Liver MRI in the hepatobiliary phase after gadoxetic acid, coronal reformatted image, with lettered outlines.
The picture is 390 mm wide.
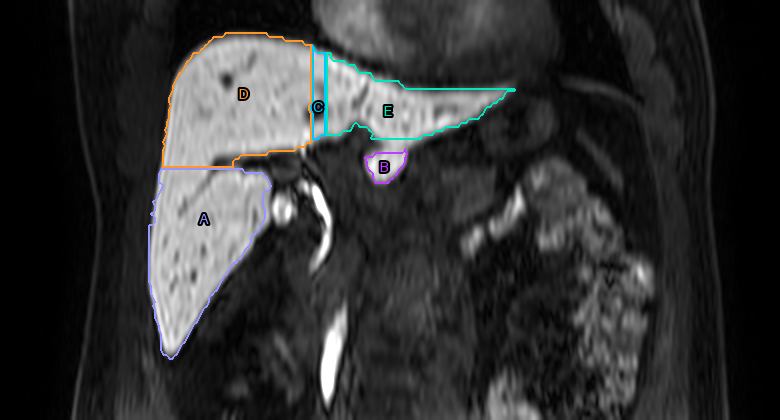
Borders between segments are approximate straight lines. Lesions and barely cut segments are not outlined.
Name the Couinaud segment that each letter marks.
A: segment V
B: segment I
C: segment IV
D: segment VIII
E: segment II